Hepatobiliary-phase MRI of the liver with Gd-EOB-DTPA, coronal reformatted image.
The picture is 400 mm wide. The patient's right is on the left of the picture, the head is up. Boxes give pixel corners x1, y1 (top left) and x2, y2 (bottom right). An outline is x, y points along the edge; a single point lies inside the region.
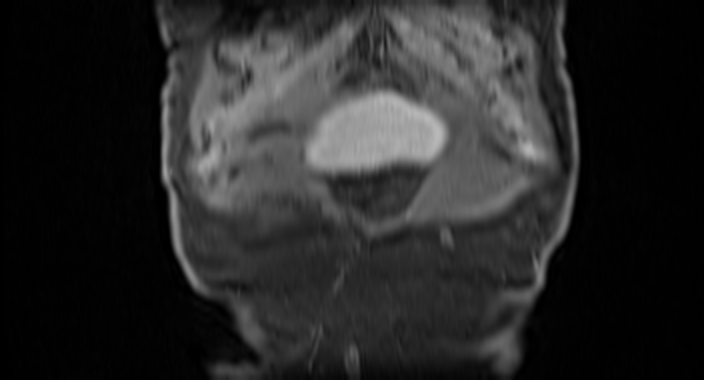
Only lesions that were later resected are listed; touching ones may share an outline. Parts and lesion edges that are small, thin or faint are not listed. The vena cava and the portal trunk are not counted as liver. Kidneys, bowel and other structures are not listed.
The liver lies at x1=304 y1=90 x2=449 y2=173.
No resected lesion lies on this slice.